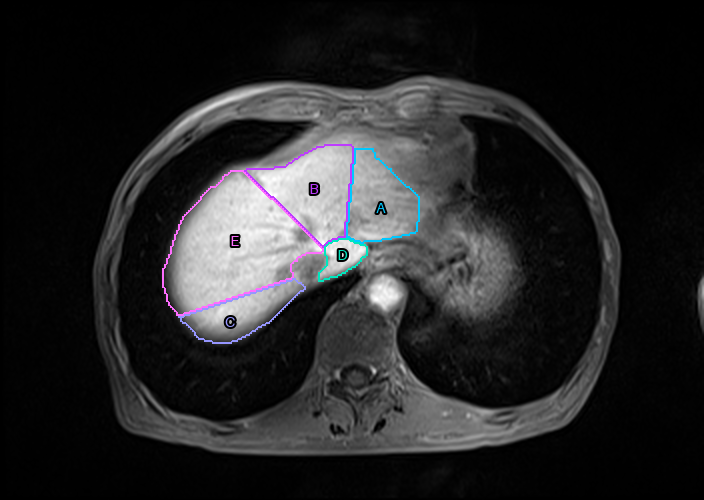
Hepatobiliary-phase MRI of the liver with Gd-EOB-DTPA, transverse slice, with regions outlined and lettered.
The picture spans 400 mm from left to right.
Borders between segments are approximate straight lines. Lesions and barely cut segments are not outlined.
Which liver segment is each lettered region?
A: segment II
B: segment IV
C: segment VII
D: segment I
E: segment VIII